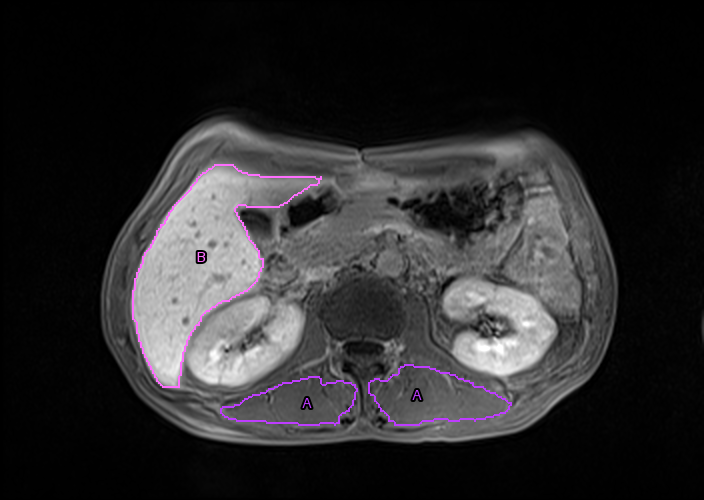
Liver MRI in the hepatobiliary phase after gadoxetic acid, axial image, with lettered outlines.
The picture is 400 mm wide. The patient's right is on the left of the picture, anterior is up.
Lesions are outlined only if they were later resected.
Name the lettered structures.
A: back muscle group (paraspinal)
B: liver